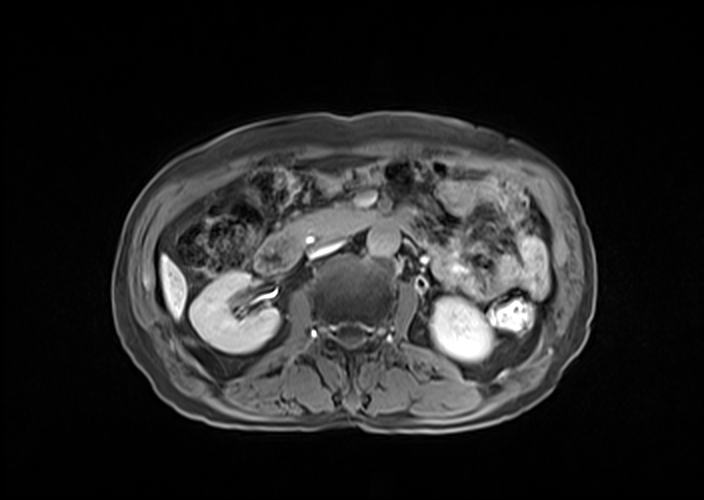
Liver MRI in the hepatobiliary phase after gadoxetic acid, transverse slice.
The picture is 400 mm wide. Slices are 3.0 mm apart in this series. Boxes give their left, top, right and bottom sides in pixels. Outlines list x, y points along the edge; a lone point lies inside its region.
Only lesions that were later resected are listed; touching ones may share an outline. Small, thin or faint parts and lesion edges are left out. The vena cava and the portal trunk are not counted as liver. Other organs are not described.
The liver lies at outline (164, 258) (167, 258) (181, 272) (185, 280) (185, 301) (179, 315) (174, 315) (166, 297) (164, 280) (162, 279) (162, 260). The right back muscle group (paraspinal) is seen at outline (320, 360) (331, 360) (343, 368) (343, 385) (331, 394) (331, 411) (316, 413) (304, 407) (297, 415) (260, 413) (238, 407) (226, 397) (230, 386) (277, 376) (292, 364) (317, 370). The left back muscle group (paraspinal) is seen at outline (366, 362) (425, 374) (430, 380) (461, 378) (475, 384) (481, 399) (473, 411) (457, 415) (418, 415) (409, 407) (374, 413) (368, 409) (372, 394) (360, 383) (362, 366).
No resected lesion lies on this slice.